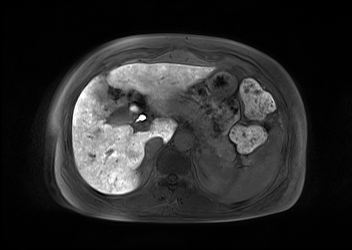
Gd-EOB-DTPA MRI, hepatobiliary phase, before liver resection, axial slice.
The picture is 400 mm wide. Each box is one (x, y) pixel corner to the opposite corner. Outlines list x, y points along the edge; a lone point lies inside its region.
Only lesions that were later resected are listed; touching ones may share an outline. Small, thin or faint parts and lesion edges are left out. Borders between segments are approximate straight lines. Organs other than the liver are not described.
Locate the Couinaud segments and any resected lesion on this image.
Segment I lies at (164, 128). Segment III: (160, 83). Segment IV is seen at (97, 88). Segment V: (91, 136). Segment VI: (114, 174). Hepatic lesion: (128, 150) to (136, 156), lying in segment VI, extending into segment V, 11 mm across on this slice.